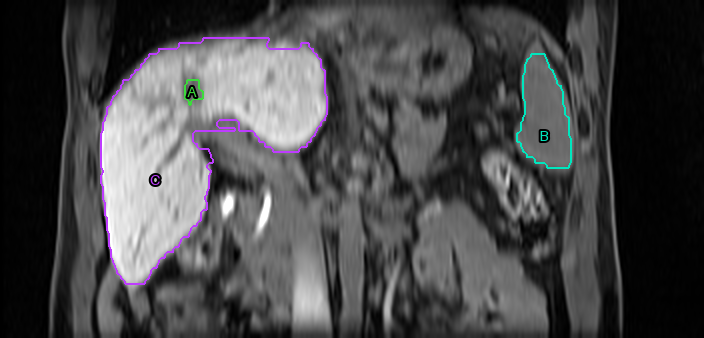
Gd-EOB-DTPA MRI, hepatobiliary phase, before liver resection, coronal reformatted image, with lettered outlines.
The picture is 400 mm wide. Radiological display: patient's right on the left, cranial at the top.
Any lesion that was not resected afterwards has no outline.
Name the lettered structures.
A: liver lesion (later resected)
B: spleen
C: liver